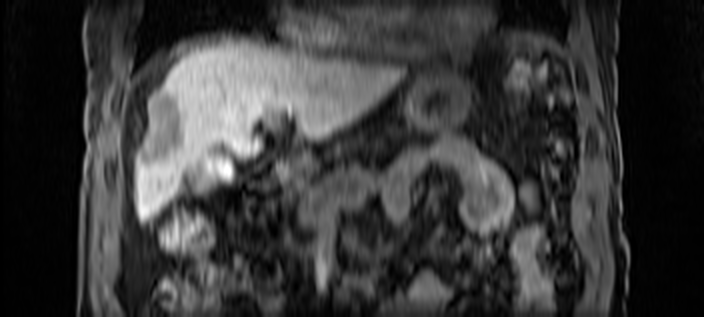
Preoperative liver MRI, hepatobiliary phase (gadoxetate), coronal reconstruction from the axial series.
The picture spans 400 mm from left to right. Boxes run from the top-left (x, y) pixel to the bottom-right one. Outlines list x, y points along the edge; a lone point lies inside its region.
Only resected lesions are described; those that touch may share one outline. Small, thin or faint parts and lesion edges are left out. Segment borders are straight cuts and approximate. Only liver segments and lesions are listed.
S2: outline 320,58 344,58 346,63 390,63 393,69 401,70 401,77 368,110 304,110 320,88. S3 is seen at outline 299,111 361,111 361,114 346,121 344,126 335,126 324,136 305,136 298,120. S4: outline 223,37 258,42 275,53 319,58 319,88 303,110 259,115 253,122 251,135 263,151 248,163 239,163 234,152 208,152 168,130 168,75 187,53. S5 is seen at outline 143,142 190,142 207,149 203,157 197,157 194,163 187,165 175,194 152,216 141,216 138,209 134,154. S8 occupies outline 167,79 167,130 169,132 178,132 181,137 188,137 189,141 145,142 144,138 148,135 148,128 150,125 150,112 148,109 150,104 150,96 156,95 159,90 162,90. The liver lesion lies at (138, 95) to (185, 168), in S4, S5 and S8, 45 mm across on this slice, darker than the surrounding parenchyma.